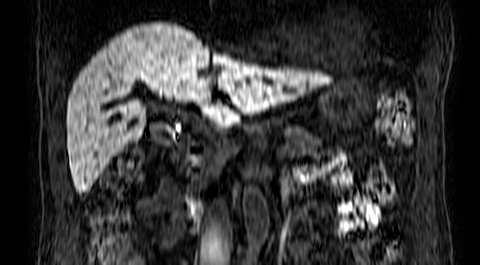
Gd-EOB-DTPA MRI, hepatobiliary phase, before liver resection, coronal reformatted image.
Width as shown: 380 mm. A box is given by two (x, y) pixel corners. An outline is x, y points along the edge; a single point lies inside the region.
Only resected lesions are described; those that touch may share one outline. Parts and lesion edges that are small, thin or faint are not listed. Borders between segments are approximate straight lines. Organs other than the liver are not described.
Anatomy and findings:
- S1: outline (203, 88) (211, 88) (213, 101) (221, 101) (226, 103) (227, 106) (231, 106) (232, 109) (237, 109) (240, 114) (238, 123) (229, 125) (228, 128) (220, 128) (219, 125) (207, 118) (194, 100) (197, 93) (202, 91)
- S2: (211, 56)-(329, 90)
- S3: (225, 91)-(303, 115)
- S4: outline (200, 73) (210, 73) (211, 87) (203, 87) (202, 90) (200, 90) (199, 86) (197, 85) (200, 78) (203, 77) (200, 75)
- S5: (67, 96)-(144, 191)
- S8: (70, 23)-(202, 95)